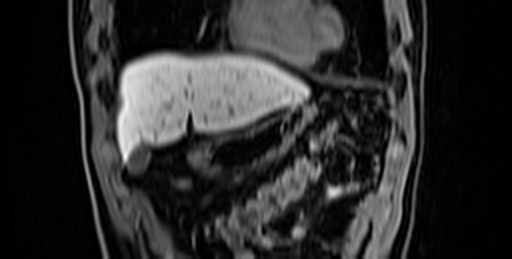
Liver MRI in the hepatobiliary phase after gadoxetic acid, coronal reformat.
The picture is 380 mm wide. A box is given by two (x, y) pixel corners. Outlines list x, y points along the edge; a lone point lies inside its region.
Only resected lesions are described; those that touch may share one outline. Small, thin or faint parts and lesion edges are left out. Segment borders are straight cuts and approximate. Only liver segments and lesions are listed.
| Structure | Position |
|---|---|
| Couinaud segment II | (237, 70) |
| Couinaud segment III | (220, 107) |
| Couinaud segment IV | (159, 93) |
No lesion that was later resected is cut by this slice.